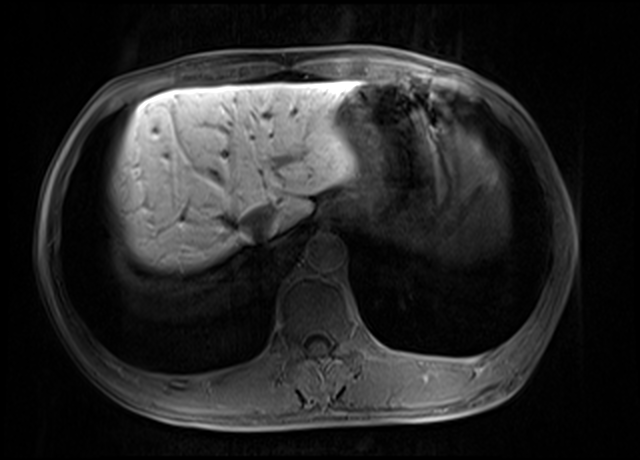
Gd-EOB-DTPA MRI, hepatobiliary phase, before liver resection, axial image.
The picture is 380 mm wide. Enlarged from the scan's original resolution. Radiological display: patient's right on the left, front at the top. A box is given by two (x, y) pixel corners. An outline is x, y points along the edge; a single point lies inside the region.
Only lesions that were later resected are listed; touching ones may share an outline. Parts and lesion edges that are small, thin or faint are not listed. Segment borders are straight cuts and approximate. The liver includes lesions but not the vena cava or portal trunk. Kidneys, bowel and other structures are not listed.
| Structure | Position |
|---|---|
| liver | outline (274, 82) (353, 84) (333, 108) (333, 123) (355, 160) (353, 177) (308, 195) (311, 211) (289, 227) (274, 229) (276, 208) (271, 203) (260, 203) (245, 215) (228, 219) (229, 227) (239, 232) (241, 237) (211, 261) (183, 269) (144, 263) (128, 245) (126, 224) (112, 195) (116, 162) (128, 124) (138, 106) (170, 90) (255, 86) |
| spleen | outline (490, 190) (497, 192) (497, 247) (495, 251) (479, 259) (450, 259) (449, 257) (442, 257) (440, 250) (446, 247) (452, 236) (457, 234) (458, 230) (474, 215) (482, 198) (487, 196) |
No lesion that was later resected is cut by this slice.